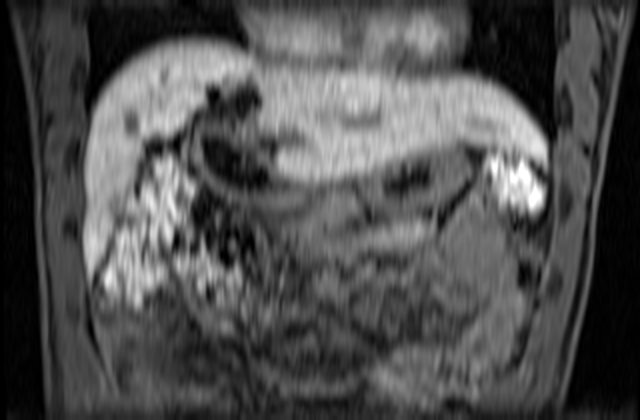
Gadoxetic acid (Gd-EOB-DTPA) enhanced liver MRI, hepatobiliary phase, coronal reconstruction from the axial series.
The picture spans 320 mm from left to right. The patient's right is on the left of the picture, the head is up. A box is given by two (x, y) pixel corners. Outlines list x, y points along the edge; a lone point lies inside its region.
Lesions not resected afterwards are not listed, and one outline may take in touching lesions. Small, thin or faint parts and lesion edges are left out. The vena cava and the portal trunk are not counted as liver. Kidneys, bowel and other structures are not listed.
Located structures:
- Liver: outline (163, 42) (226, 42) (265, 70) (480, 77) (521, 106) (541, 134) (545, 159) (524, 146) (451, 139) (344, 181) (293, 181) (278, 166) (286, 134) (252, 124) (260, 103) (254, 85) (209, 83) (174, 132) (143, 141) (131, 180) (109, 204) (101, 257) (89, 265) (86, 162) (96, 106) (127, 63)
- Hepatic lesion: outline (123, 105) (136, 105) (137, 106) (137, 110) (139, 113) (139, 124) (141, 127) (141, 138) (140, 139) (127, 139) (126, 134) (122, 131) (122, 106); measuring 19 mm on this slice; hypointense relative to the liver